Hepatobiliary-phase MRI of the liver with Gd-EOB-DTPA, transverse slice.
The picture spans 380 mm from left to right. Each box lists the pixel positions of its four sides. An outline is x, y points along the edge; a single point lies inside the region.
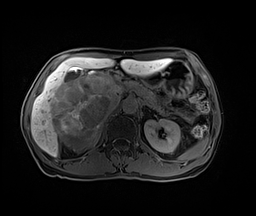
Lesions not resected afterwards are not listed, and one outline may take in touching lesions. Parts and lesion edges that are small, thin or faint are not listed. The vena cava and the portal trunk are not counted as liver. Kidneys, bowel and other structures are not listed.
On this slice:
- Liver: left=31, top=56, right=121, bottom=157 and left=120, top=58, right=172, bottom=74
- Spleen: outline (207, 138) (208, 138) (207, 144) (201, 153) (189, 159) (180, 159) (178, 158) (178, 157) (181, 156) (186, 151) (191, 149) (194, 146) (197, 145)
- Paraspinal muscle group (erector spinae): box left=64, top=152, right=115, bottom=173 and point (115, 157) and box left=123, top=153, right=179, bottom=175
- Liver lesion: left=51, top=76, right=121, bottom=150; measuring 120 mm on this slice; hypointense relative to the liver